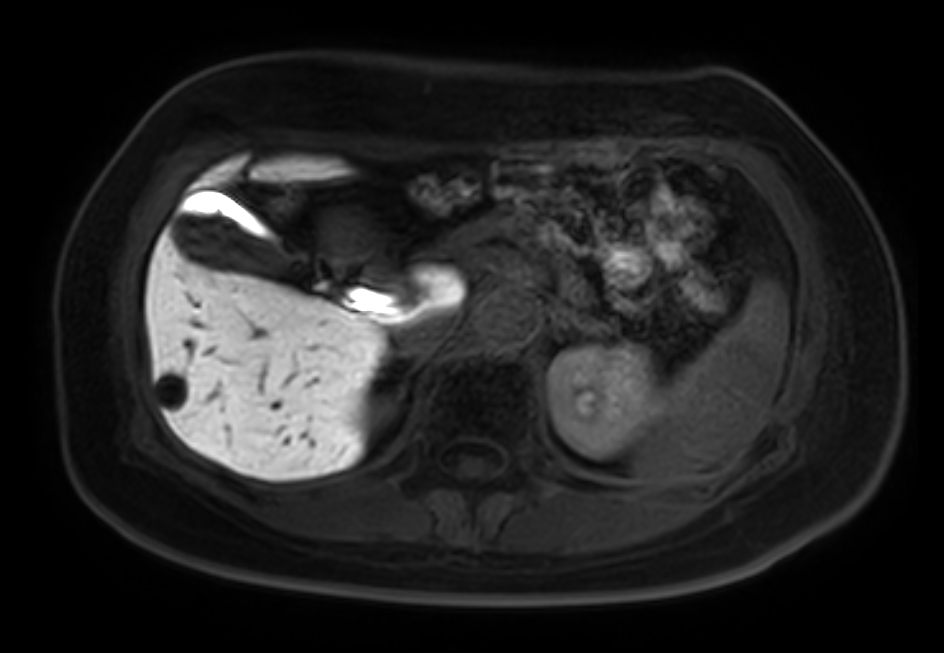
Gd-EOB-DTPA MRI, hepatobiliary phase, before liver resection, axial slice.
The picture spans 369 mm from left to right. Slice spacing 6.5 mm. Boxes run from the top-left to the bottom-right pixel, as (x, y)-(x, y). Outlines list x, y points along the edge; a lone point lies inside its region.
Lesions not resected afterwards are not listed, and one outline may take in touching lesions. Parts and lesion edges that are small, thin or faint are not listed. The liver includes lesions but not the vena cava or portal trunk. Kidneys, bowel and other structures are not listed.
The liver lies at outline (163, 236) (184, 260) (205, 270) (308, 293) (363, 315) (401, 314) (421, 307) (430, 288) (411, 279) (413, 268) (456, 271) (463, 289) (455, 302) (422, 317) (375, 322) (382, 346) (369, 367) (359, 412) (359, 446) (348, 463) (307, 475) (269, 477) (239, 469) (191, 444) (164, 415) (154, 383) (154, 345) (146, 309) (150, 265) and point (225, 171) and outline (284, 159) (332, 161) (337, 163) (342, 170) (338, 174) (320, 179) (274, 180) (259, 177) (256, 174) (256, 170) (260, 166). Spleen: outline (766, 281) (775, 283) (782, 295) (783, 351) (757, 419) (717, 460) (686, 472) (637, 476) (633, 464) (648, 434) (668, 413) (675, 379) (690, 372) (726, 336) (753, 290). The right back muscle group (paraspinal) is seen at outline (383, 480) (396, 483) (411, 502) (425, 504) (439, 487) (453, 487) (469, 509) (468, 538) (439, 536) (437, 514) (432, 511) (429, 538) (400, 538) (316, 534) (272, 520) (259, 510) (265, 504) (297, 504). The left back muscle group (paraspinal) occupies outline (493, 492) (513, 495) (513, 515) (558, 492) (587, 500) (686, 506) (692, 508) (692, 517) (660, 533) (622, 541) (509, 547) (500, 543) (496, 532) (487, 540) (476, 527) (477, 511).